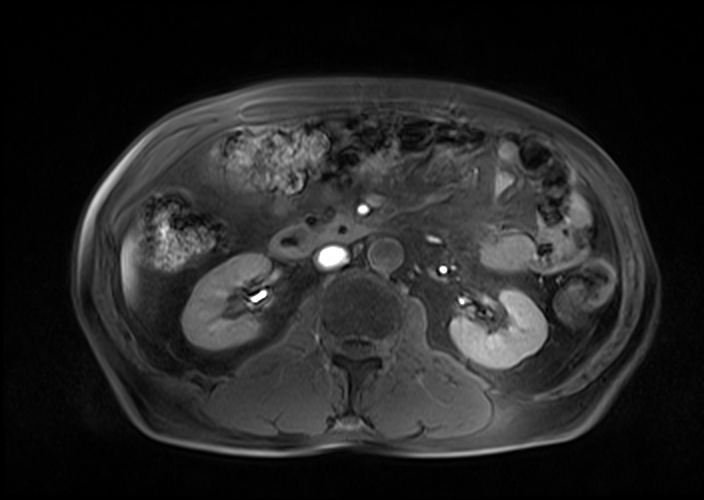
Hepatobiliary-phase MRI of the liver with Gd-EOB-DTPA, transverse slice.
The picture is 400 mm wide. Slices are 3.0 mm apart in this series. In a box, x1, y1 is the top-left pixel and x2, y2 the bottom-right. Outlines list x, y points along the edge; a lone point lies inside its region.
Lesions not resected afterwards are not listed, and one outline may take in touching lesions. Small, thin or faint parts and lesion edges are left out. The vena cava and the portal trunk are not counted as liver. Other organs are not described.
Located structures:
- Liver: x1=122 y1=240 x2=133 y2=299
No lesion that was later resected is cut by this slice.